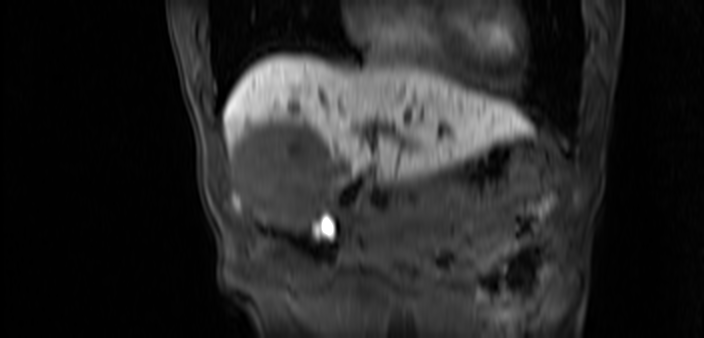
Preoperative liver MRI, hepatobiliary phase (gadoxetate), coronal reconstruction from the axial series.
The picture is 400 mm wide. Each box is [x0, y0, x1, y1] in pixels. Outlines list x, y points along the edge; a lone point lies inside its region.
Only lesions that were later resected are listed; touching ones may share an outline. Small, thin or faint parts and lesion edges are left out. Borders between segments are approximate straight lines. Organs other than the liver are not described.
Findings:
- Segment II: outline 436,74 454,79 457,85 474,90 477,95 506,100 531,125 409,126 408,122 414,120 422,107 436,98
- Segment III: [372, 126, 533, 179]
- Segment IV: outline 278,58 318,58 335,69 400,69 403,64 435,74 435,98 375,154 357,175 360,184 345,186 367,194 335,194 330,216 294,231 278,231
- Segment V: [226, 127, 277, 231]
- Segment VIII: [224, 58, 277, 126]
- Hepatic lesion: [226, 116, 355, 226]; located in segment IV, partly also segment V; longest diameter 74 mm here; hypointense to the surrounding liver